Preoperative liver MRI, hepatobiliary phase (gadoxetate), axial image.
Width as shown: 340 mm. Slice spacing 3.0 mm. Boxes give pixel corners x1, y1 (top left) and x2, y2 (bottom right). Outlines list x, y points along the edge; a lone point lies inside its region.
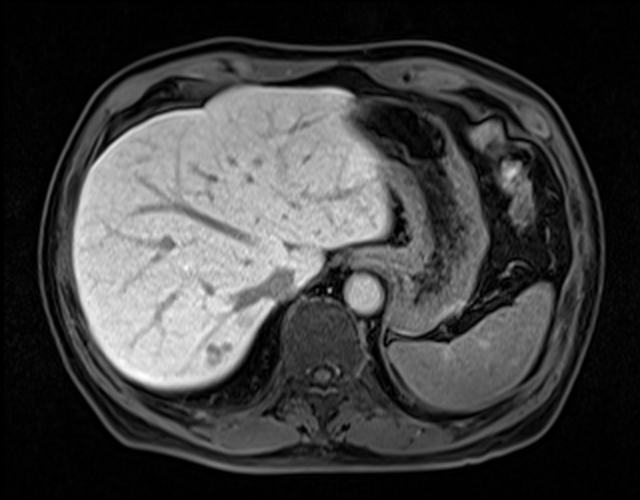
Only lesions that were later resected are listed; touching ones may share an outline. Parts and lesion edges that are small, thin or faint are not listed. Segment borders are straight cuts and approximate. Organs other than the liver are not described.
Segment I is seen at outline 304,246 321,250 325,254 325,265 315,279 299,289 292,289 290,274 284,271 284,262 290,259 290,252 294,248. Segment II is seen at outline 256,86 335,86 342,92 355,94 357,103 347,114 347,127 373,152 385,176 395,214 395,223 387,235 358,239 329,249 313,243 284,247 252,97. Segment IV occupies outline 232,86 251,90 281,241 289,254 285,261 108,151 112,142 150,118 184,108 203,108 208,100. Segment VII lies at outline 136,272 273,272 261,284 261,295 271,302 271,309 249,338 241,359 217,381 201,387 140,383 108,361 76,285 76,274. Segment VIII: outline 104,150 261,246 283,262 283,269 74,273 72,226 78,192 88,166. Focal liver lesion: outline 210,342 213,342 216,346 219,346 222,342 229,342 233,346 233,349 229,353 223,354 221,363 213,369 210,369 206,365 206,346, located in segment VII, measuring 18 mm on this slice, hypointense relative to the liver.